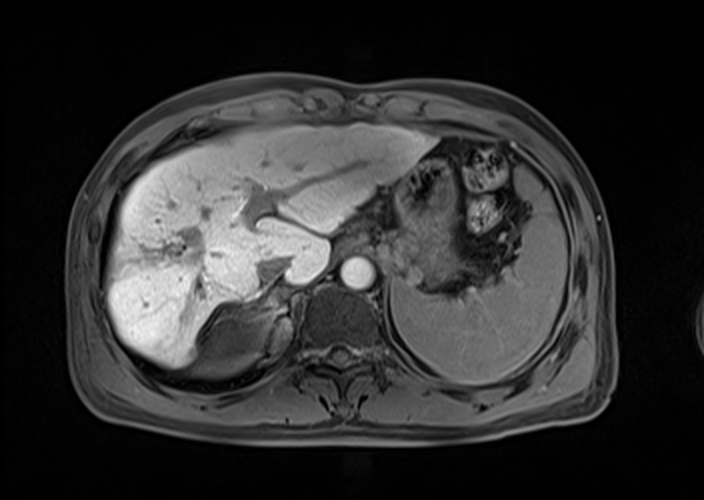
Preoperative liver MRI, hepatobiliary phase (gadoxetate), axial image.
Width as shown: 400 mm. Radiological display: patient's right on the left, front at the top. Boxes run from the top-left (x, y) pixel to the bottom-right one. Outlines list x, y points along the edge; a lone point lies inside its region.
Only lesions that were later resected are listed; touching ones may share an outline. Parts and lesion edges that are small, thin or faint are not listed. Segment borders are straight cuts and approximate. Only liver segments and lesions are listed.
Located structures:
- Segment I (caudate lobe): outline 276,218 301,226 329,242 329,261 309,283 296,285 286,281 284,270 290,267 291,257 264,259 262,238
- Segment II (left lateral section, superior): (274, 122) to (437, 235)
- Segment IV (left medial section): outline 262,126 275,128 277,187 254,183 245,208 252,222 264,216 277,216 261,239 144,177 168,156 234,132
- Segment VII (right posterior section, superior): (108, 266) to (261, 365)
- Segment VIII (right anterior section, superior): outline 142,176 257,236 263,242 263,259 253,267 116,279 116,228 120,210 128,192
- Focal liver lesion: (182, 224) to (203, 245); lying in segment VIII; measuring 13 mm on this slice; darker than the surrounding parenchyma